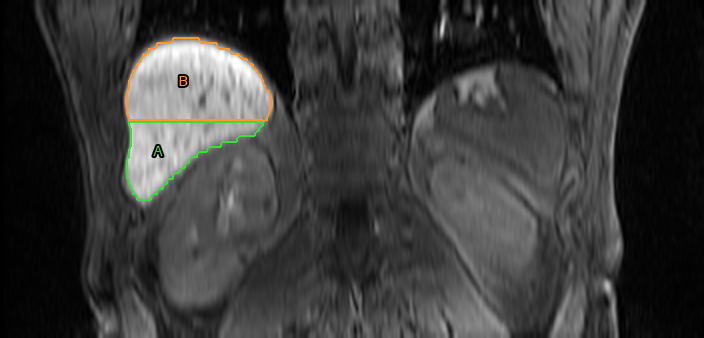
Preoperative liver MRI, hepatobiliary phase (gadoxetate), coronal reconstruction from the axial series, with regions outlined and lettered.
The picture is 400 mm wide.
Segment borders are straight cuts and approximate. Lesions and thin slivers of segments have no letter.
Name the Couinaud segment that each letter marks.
A: segment VI (right posterior section, inferior)
B: segment VII (right posterior section, superior)